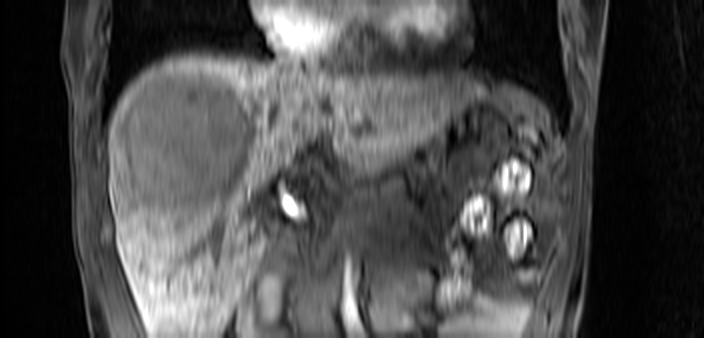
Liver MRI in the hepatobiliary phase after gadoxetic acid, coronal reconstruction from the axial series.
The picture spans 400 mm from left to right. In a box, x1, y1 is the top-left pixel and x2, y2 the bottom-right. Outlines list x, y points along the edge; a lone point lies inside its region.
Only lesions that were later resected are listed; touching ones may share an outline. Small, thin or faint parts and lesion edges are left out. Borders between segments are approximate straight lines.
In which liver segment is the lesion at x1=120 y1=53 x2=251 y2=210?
Segment 7.
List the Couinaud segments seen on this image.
Segments 2, 3, 4, 5, 6, 7 and 8.
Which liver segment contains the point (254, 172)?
Segment 8.
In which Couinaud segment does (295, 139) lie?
Segment 4.
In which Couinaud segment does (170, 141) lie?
Segment 7.